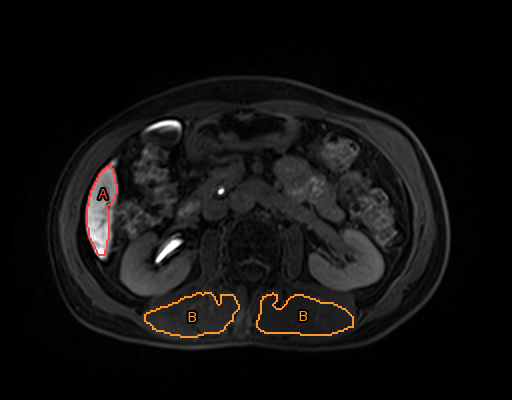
Hepatobiliary-phase MRI of the liver with Gd-EOB-DTPA, axial image, with lettered outlines.
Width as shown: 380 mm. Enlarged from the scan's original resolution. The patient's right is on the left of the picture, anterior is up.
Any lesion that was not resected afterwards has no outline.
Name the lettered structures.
A: liver
B: paraspinal muscle group (erector spinae)